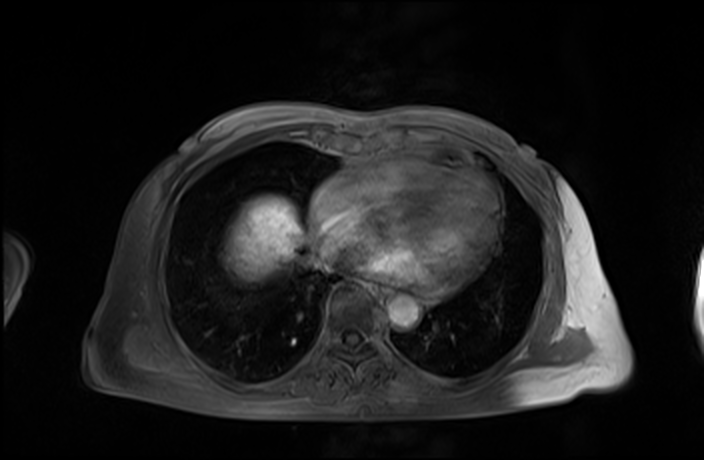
Liver MRI in the hepatobiliary phase after gadoxetic acid, transverse slice.
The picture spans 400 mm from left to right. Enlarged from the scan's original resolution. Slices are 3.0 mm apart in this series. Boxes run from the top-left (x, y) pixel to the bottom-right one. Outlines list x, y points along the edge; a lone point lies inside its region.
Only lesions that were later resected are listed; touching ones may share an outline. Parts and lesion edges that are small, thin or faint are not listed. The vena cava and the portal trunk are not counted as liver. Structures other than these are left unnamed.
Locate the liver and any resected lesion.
The liver occupies (234, 198) to (299, 273).